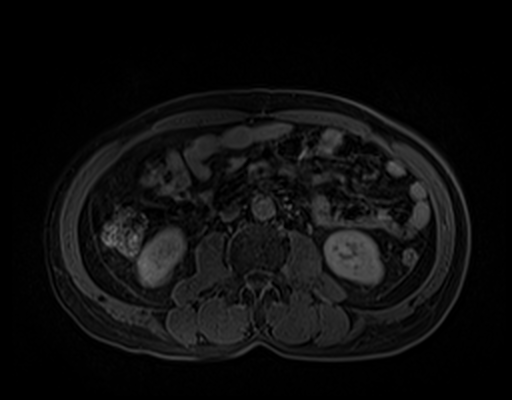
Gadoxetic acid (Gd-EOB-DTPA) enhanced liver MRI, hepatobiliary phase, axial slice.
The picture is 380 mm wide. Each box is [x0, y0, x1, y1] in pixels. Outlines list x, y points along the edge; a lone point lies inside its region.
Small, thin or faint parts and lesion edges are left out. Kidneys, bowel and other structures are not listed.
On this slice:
- Right paraspinal musculature: [166, 298, 247, 345]
- Left paraspinal musculature: [268, 292, 347, 345]